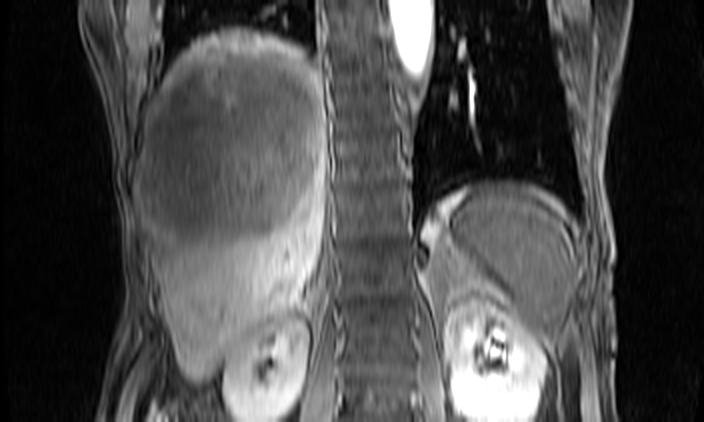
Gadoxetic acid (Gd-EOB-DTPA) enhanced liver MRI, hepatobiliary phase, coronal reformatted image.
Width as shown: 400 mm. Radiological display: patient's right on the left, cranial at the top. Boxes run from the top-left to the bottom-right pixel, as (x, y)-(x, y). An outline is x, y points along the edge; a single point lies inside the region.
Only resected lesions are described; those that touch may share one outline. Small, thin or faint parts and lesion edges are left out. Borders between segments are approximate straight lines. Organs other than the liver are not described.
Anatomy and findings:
- Couinaud segment VI: outline (157, 274) (310, 274) (311, 278) (305, 280) (298, 305) (285, 310) (283, 315) (267, 315) (264, 321) (251, 326) (229, 349) (205, 383) (195, 384) (178, 367) (162, 299) (162, 280) (156, 278)
- Couinaud segment VII: outline (213, 32) (272, 32) (298, 47) (311, 64) (323, 106) (319, 114) (327, 159) (321, 246) (312, 274) (154, 272) (152, 254) (146, 251) (144, 241) (136, 175) (168, 69) (199, 37) (210, 37)
- Liver lesion: outline (221, 42) (295, 48) (285, 56) (313, 85) (319, 117) (309, 149) (319, 183) (253, 257) (163, 273) (142, 209) (152, 122) (174, 69) (198, 56) (192, 48); located in Couinaud segment VII; measuring 148 mm on this slice; hypointense to the surrounding liver